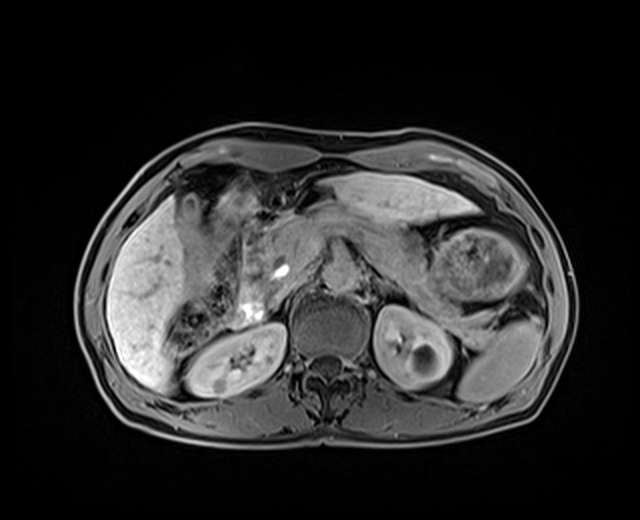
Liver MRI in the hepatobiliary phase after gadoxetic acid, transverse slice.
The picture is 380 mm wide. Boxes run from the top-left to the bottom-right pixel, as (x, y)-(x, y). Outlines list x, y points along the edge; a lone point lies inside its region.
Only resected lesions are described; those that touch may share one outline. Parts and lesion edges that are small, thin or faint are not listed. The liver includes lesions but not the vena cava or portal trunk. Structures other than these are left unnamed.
Liver: (104, 194)-(185, 395) and (314, 170)-(481, 223). Spleen: outline (522, 322) (529, 324) (537, 336) (537, 345) (525, 373) (493, 395) (481, 399) (462, 395) (460, 388) (470, 368) (500, 343) (506, 330). Right paraspinal muscle group (erector spinae): (192, 388)-(321, 433). The left paraspinal muscle group (erector spinae) is seen at (330, 392)-(457, 433).
This slice passes through no resected lesion.